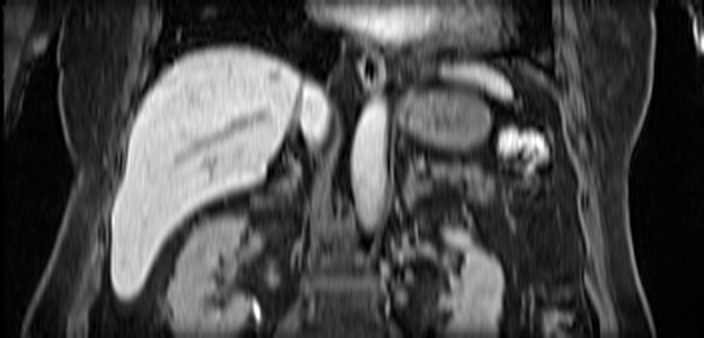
Gadoxetic acid (Gd-EOB-DTPA) enhanced liver MRI, hepatobiliary phase, coronal reformat.
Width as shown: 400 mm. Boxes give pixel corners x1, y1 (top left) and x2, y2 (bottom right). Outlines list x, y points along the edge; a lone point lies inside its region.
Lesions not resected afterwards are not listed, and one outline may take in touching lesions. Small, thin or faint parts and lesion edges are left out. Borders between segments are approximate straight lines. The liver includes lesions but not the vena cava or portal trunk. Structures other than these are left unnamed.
{"liver": "outline 218,48 241,48 243,53 258,53 295,70 299,88 289,120 273,157 267,159 261,183 235,189 233,194 219,194 216,200 205,200 198,210 191,210 161,244 141,289 130,300 121,300 110,267 112,212 124,178 132,122 148,91 160,83 173,63 195,53 216,53 and box x1=300 y1=79 x2=329 y2=142 and outline 441,63 482,63 485,69 492,69 495,74 503,75 511,85 511,98 499,99 496,94 483,89 480,83 470,83 468,78 455,78 452,73 443,73"}